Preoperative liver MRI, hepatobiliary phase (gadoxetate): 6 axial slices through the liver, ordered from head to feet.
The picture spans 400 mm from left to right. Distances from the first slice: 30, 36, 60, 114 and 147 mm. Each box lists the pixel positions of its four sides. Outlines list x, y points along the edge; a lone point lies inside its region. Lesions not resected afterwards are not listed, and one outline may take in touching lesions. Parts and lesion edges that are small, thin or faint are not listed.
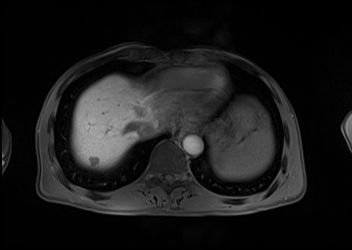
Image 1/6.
Cuts the liver.
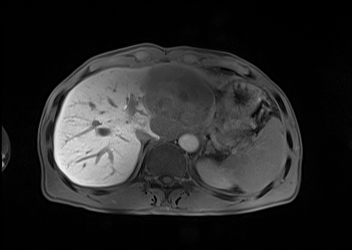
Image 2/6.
Cuts the liver. Lesion at left=139, top=64, right=215, bottom=140, longest diameter 90 mm here, hypointense relative to the liver.
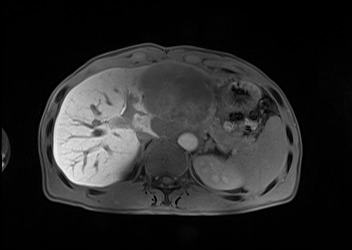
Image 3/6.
Cuts the liver. Lesion at left=138, top=61, right=216, bottom=136, 95 mm across on this slice, hypointense relative to the liver.
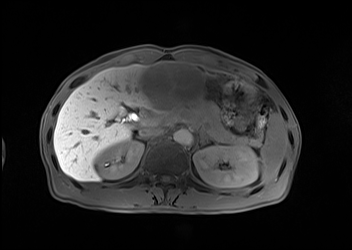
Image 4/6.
Cuts the liver. Lesion at left=139, top=61, right=208, bottom=112, longest diameter 80 mm here, hypointense relative to the liver.
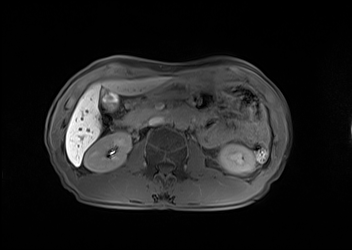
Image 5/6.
Cuts the liver.
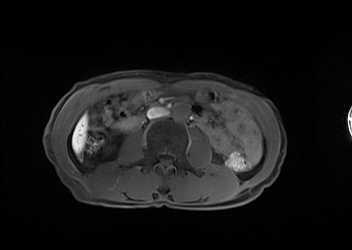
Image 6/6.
Cuts the liver.
Summary: lesion, up to 96 mm across; later resected. Pathology after resection: hepatocellular carcinoma.